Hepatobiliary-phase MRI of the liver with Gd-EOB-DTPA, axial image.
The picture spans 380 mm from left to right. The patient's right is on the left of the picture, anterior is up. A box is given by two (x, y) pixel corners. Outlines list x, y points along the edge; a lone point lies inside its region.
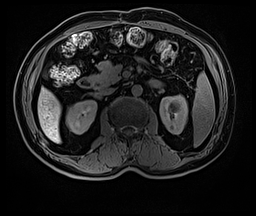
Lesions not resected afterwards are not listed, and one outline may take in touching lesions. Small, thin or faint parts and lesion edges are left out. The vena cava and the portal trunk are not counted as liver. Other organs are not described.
The liver occupies (38, 87)-(60, 142). The spleen occupies (193, 74)-(216, 146). Right paraspinal musculature: (77, 143)-(125, 171). The left paraspinal musculature occupies (132, 137)-(178, 168).